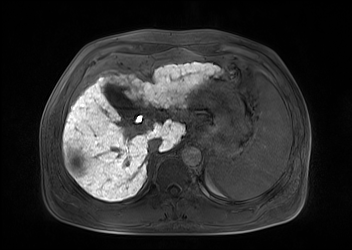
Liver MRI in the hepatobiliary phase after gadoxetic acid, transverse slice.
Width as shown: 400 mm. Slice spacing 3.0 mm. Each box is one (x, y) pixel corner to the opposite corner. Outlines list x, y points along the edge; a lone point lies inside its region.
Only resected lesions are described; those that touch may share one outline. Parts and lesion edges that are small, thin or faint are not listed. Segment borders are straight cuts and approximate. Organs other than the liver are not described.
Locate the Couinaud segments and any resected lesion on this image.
Segment I (caudate lobe) occupies outline 167,119 183,124 185,133 180,136 181,140 177,144 165,151 159,151 158,147 161,145 161,140 157,137 148,138 146,134 149,130 151,131 154,128 155,123 162,123. Segment III (left lateral section, inferior) lies at outline 188,61 213,63 220,66 221,69 189,91 186,100 181,104 177,103 165,108 158,107 152,97 154,70 167,63. Segment IV (left medial section): outline 116,74 134,74 142,81 152,83 152,104 150,104 146,108 134,106 131,99 124,93 124,91 129,88 128,86 120,86 113,83 101,85 97,81 102,76. Segment V (right anterior section, inferior) lies at outline 96,83 98,84 109,105 120,116 121,121 119,125 122,130 129,137 138,134 146,135 148,139 145,148 111,149 70,147 63,149 63,136 67,117 82,94. Segment VI (right posterior section, inferior) is seen at outline 70,148 111,150 146,149 145,158 147,161 147,166 145,181 136,192 136,194 130,197 116,201 99,199 85,190 68,172 65,164 64,150. The focal liver lesion is seen at outline 70,147 76,148 83,154 85,158 86,172 81,177 75,176 70,172 68,168 65,152, lying in segment VI, 37 mm across on this slice, hypointense relative to the liver.